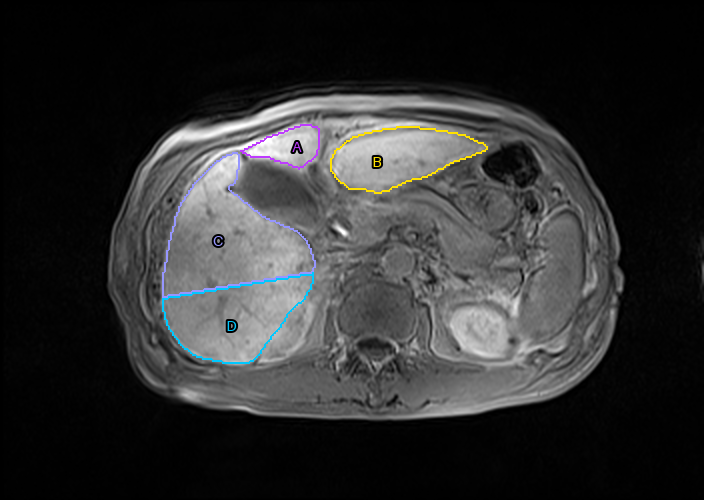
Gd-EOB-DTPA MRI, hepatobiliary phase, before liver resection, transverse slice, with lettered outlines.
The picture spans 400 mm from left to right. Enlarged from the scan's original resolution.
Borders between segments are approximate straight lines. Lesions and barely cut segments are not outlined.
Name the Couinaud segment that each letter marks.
A: segment IV
B: segment III
C: segment V
D: segment VI